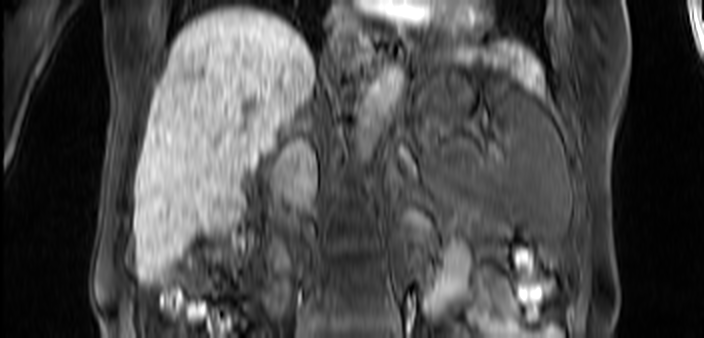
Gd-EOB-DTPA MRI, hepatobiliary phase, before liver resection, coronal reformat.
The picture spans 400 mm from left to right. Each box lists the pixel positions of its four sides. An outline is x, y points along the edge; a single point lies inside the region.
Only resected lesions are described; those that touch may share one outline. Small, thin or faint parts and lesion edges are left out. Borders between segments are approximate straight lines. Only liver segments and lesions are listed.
Segment II: outline (501, 42) (520, 42) (529, 53) (537, 54) (543, 70) (543, 88) (540, 94) (535, 94) (530, 85) (524, 83) (522, 75) (513, 73) (504, 62) (489, 62) (486, 57) (460, 56) (461, 53) (466, 53) (468, 48) (498, 48). Segment VI lies at outline (147, 126) (279, 127) (269, 151) (243, 170) (241, 220) (199, 226) (185, 252) (158, 279) (142, 278) (134, 225) (138, 164) (146, 162) (144, 154) (154, 146). Segment VII is seen at outline (227, 5) (267, 11) (291, 27) (313, 59) (315, 83) (307, 109) (295, 110) (284, 126) (153, 126) (152, 106) (178, 72) (180, 59) (172, 51) (174, 43) (191, 21) (208, 11) (224, 11). Segment VIII is seen at outline (171, 52) (179, 59) (177, 72) (173, 75) (169, 88) (163, 91) (161, 98) (155, 101) (150, 110) (154, 85) (162, 83) (162, 75) (168, 67).